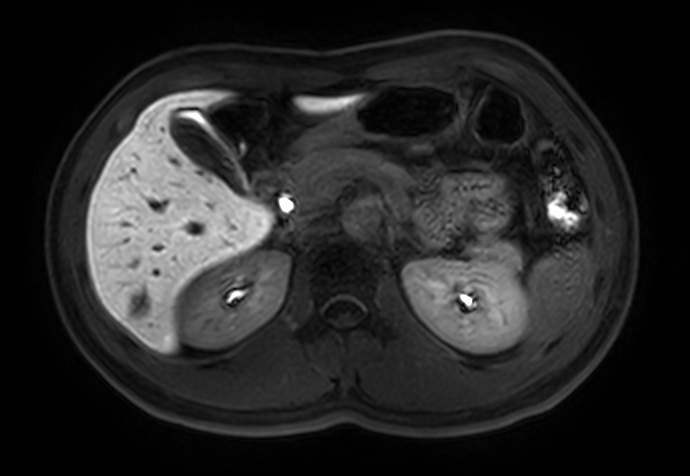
Gd-EOB-DTPA MRI, hepatobiliary phase, before liver resection, axial slice.
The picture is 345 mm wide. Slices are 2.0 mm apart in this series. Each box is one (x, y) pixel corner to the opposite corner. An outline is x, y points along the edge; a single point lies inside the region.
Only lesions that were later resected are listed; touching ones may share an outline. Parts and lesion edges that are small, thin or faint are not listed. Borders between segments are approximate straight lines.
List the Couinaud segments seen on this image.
Segments 3, 4, 5 and 6.
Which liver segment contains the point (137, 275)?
Segment 6.
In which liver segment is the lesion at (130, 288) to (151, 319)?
Segment 6.
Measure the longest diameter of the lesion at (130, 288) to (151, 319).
About 17 mm.
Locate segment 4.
Outline 190,92 217,92 221,94 221,97 205,105 192,105 191,103 187,105 176,105 170,97 177,96 178,94 189,94.